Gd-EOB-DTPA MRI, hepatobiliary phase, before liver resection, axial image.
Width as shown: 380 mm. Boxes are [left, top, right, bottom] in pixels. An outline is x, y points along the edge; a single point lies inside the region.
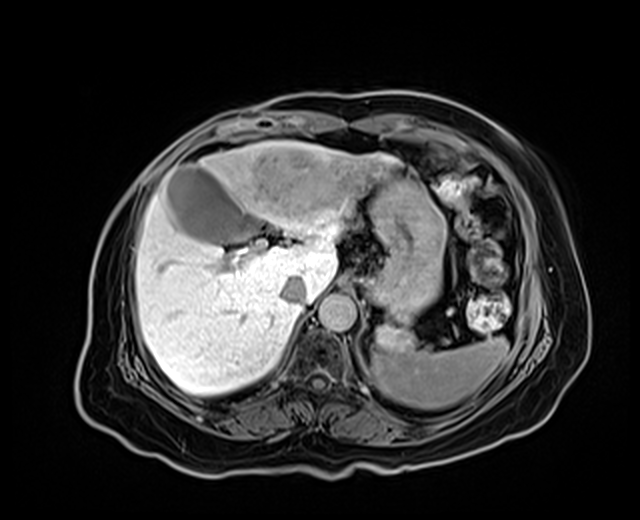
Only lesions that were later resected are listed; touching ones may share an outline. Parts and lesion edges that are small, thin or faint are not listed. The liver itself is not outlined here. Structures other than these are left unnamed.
{"spleen": "[372, 338, 505, 403]", "liver lesion": "[248, 146, 397, 231]; measuring 89 mm on this slice"}